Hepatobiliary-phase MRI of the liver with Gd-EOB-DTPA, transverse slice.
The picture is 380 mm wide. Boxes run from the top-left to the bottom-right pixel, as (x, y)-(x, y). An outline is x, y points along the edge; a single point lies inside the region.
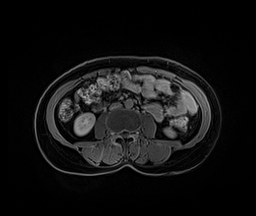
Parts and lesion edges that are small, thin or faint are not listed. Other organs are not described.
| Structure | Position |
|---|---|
| right paraspinal muscle group (erector spinae) | outline (107, 146) (111, 148) (113, 148) (115, 146) (120, 146) (123, 151) (123, 156) (112, 163) (107, 163) (101, 160) (99, 164) (97, 165) (93, 165) (87, 161) (83, 156) (84, 150) (87, 148) (105, 148) |
| left paraspinal muscle group (erector spinae) | outline (144, 144) (145, 144) (146, 147) (151, 144) (161, 144) (163, 146) (170, 149) (170, 155) (161, 162) (155, 163) (148, 158) (147, 158) (144, 162) (136, 162) (141, 156) (139, 154) (134, 159) (132, 159) (131, 145) (140, 147) |